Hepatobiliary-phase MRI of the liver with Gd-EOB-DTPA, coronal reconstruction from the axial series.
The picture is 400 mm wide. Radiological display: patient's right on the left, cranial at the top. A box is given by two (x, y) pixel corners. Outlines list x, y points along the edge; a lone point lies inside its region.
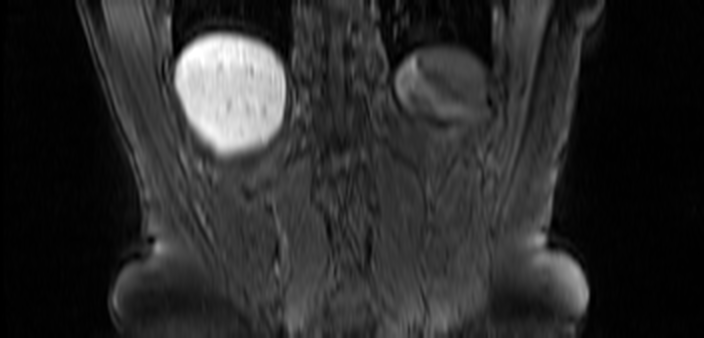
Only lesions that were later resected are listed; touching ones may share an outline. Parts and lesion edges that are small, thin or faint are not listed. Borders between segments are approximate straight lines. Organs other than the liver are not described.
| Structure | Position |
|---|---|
| segment 6 | (188, 116)-(281, 152) |
| segment 7 | (176, 32)-(287, 116) |